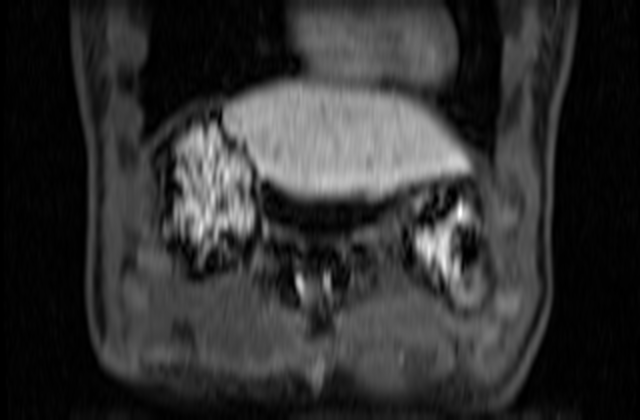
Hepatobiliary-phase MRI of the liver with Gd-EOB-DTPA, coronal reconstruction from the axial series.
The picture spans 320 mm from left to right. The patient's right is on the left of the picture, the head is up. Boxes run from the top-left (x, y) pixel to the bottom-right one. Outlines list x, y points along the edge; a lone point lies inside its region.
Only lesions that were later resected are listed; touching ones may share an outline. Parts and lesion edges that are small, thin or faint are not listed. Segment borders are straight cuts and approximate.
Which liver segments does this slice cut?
Segments II, III and IV.
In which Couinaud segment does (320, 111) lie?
Segment II.
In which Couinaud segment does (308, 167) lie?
Segment III.
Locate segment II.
Outline 299,84 340,84 343,91 388,91 391,98 408,98 411,105 420,105 423,112 437,120 447,139 252,139 253,133 268,133 271,126 286,117.
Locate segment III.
Outline 251,139 452,140 463,155 463,166 457,167 454,174 423,174 420,181 401,181 398,188 357,188 354,195 293,195 290,188 281,188 278,181 260,173 248,145.
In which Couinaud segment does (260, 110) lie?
Segment IV.